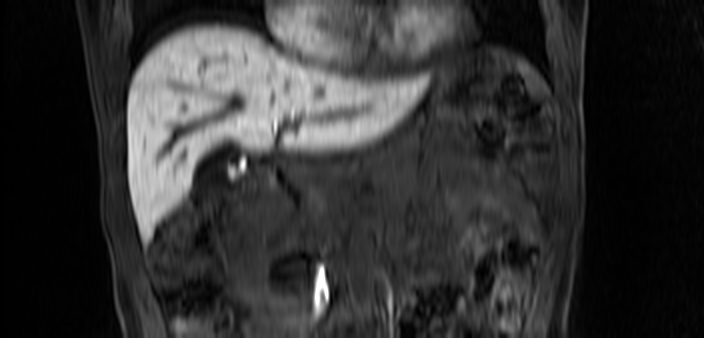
Preoperative liver MRI, hepatobiliary phase (gadoxetate), coronal reformat.
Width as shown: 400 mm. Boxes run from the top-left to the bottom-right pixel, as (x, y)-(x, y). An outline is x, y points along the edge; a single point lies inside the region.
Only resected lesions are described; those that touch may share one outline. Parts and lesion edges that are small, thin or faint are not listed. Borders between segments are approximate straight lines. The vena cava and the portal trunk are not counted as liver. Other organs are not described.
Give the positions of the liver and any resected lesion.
The liver is seen at outline (201, 21) (242, 26) (279, 58) (313, 74) (340, 74) (355, 85) (402, 85) (413, 74) (426, 74) (429, 83) (403, 120) (385, 131) (380, 142) (364, 147) (285, 147) (283, 142) (258, 152) (235, 142) (213, 147) (195, 165) (187, 194) (169, 207) (144, 246) (128, 172) (128, 85) (148, 48) (169, 32).
No resected lesion lies on this slice.